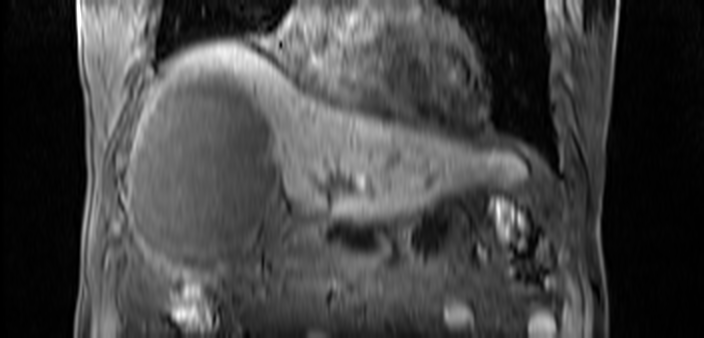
Liver MRI in the hepatobiliary phase after gadoxetic acid, coronal reformat.
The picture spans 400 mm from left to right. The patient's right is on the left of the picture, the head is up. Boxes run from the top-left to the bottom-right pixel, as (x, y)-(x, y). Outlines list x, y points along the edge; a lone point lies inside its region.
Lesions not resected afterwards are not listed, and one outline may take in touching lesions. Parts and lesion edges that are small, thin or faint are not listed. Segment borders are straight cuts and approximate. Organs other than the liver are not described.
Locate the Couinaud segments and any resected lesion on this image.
Segment II: outline (337, 116) (362, 116) (364, 121) (388, 121) (391, 127) (434, 132) (483, 153) (512, 153) (523, 165) (523, 172) (520, 179) (349, 179) (344, 165) (350, 138). Segment III: outline (354, 180) (475, 180) (475, 183) (465, 184) (462, 189) (445, 189) (443, 194) (435, 194) (432, 200) (427, 200) (416, 210) (403, 210) (400, 216) (333, 216) (330, 207) (339, 195) (352, 194) (356, 188). Segment IV occupies outline (282, 74) (295, 90) (301, 91) (301, 98) (309, 106) (332, 111) (349, 138) (343, 173) (331, 173) (323, 180) (321, 194) (325, 196) (325, 204) (322, 210) (309, 210) (298, 200) (291, 200) (289, 195) (286, 200) (282, 199). Segment V is seen at outline (125, 179) (281, 180) (281, 199) (287, 209) (267, 212) (265, 220) (257, 223) (263, 228) (255, 239) (257, 246) (253, 252) (239, 252) (236, 263) (185, 268) (176, 258) (151, 258) (146, 244) (134, 236) and point (210, 282). Segment VIII: outline (205, 37) (236, 37) (239, 42) (248, 42) (259, 58) (270, 58) (281, 70) (281, 179) (127, 179) (132, 162) (128, 154) (142, 114) (140, 107) (150, 85) (156, 83) (158, 64) (176, 48) (202, 42). The lesion occupies outline (185, 63) (228, 63) (239, 85) (255, 85) (289, 180) (281, 204) (255, 223) (257, 246) (214, 268) (185, 268) (130, 220) (144, 122), in segments V and VIII, longest diameter 119 mm here, darker than the surrounding parenchyma.